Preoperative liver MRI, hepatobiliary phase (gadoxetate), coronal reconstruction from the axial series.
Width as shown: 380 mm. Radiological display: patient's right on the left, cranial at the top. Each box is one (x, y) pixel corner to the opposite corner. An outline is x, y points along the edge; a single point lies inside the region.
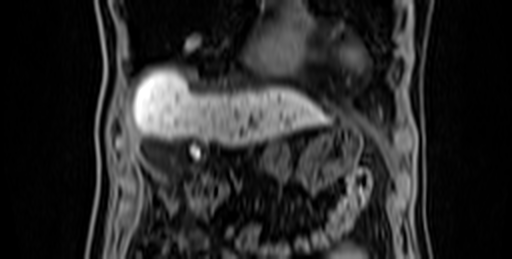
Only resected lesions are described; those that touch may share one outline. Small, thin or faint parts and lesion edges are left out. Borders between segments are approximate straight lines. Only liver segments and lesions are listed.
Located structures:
- Segment II: (220, 81) to (321, 108)
- Segment III: (216, 109) to (329, 145)
- Segment IV: (132, 69) to (225, 149)
This slice passes through no resected lesion.